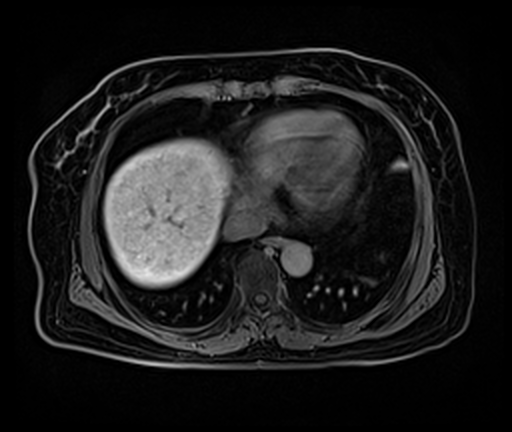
Liver MRI in the hepatobiliary phase after gadoxetic acid, axial slice.
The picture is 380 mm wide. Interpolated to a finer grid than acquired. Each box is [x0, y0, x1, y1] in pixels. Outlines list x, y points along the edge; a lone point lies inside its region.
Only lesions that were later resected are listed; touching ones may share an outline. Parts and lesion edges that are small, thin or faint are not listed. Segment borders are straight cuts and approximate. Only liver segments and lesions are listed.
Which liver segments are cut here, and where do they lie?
Segment II: outline 206,146 209,146 219,156 219,159 225,168 225,187 224,182 222,181 222,176 220,175 216,164 212,161. Segment IV: outline 178,140 195,140 205,144 205,149 223,182 223,203 219,217 108,189 114,174 130,158 148,148. Segment VII is seen at outline 204,244 211,244 205,257 187,275 171,283 146,285 132,279 122,269 124,266 156,256. Segment VIII lies at outline 106,190 219,218 213,241 156,255 122,267 112,251 106,231.
No lesion that was later resected is cut by this slice.